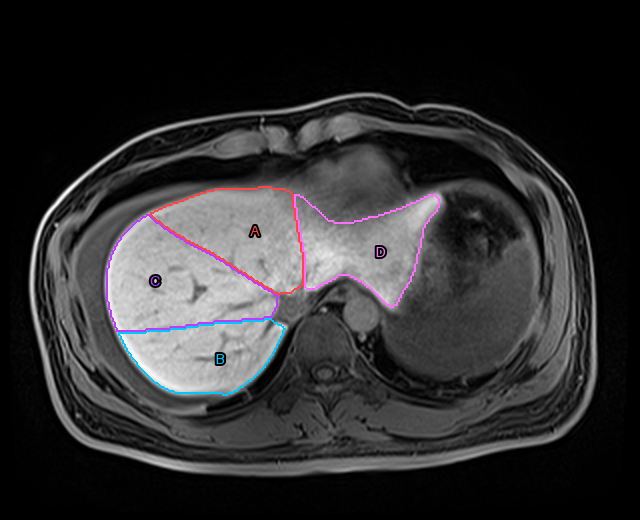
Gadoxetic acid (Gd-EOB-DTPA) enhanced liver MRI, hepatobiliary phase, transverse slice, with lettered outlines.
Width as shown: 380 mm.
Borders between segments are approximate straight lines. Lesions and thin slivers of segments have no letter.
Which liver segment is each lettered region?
A: segment IV
B: segment VII
C: segment VIII
D: segment II